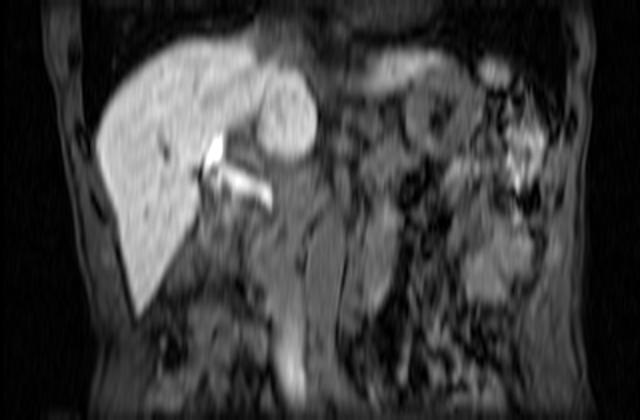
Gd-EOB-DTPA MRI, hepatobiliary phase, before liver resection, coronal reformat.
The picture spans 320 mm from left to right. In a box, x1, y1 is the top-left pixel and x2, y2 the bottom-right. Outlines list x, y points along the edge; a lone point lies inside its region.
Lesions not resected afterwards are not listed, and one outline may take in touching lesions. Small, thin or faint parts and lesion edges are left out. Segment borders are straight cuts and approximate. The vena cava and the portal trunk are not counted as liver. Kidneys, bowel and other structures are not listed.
The liver lies at outline 189,35 222,35 225,42 246,42 259,63 292,63 295,70 302,70 315,106 315,145 296,160 279,160 266,146 241,146 238,153 209,153 201,160 193,169 199,208 137,321 120,225 100,166 96,134 110,99 128,78 163,49 186,42 and outline 385,49 438,49 441,56 453,57 453,68 427,69 424,76 411,76 408,83 385,83 382,90 377,90 374,83 366,82 366,64 376,63.